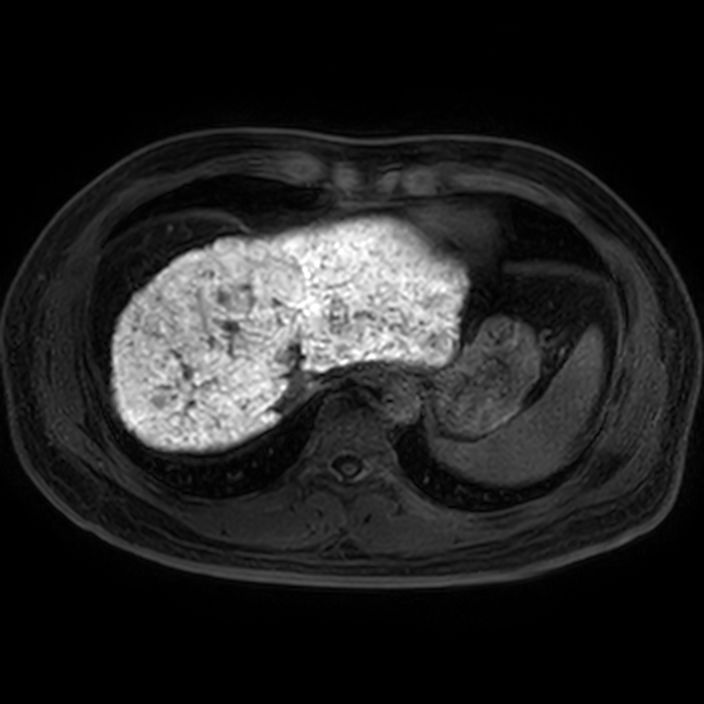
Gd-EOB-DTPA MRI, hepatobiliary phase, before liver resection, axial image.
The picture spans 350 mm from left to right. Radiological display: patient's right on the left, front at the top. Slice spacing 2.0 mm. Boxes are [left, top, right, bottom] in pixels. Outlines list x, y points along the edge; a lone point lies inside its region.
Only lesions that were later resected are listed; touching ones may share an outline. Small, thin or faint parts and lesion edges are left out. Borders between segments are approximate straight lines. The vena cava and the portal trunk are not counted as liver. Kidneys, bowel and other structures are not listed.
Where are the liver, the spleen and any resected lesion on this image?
The liver occupies outline 366,218 395,220 411,228 432,254 451,256 463,264 467,295 459,308 455,345 443,363 378,357 314,371 304,367 298,349 295,363 283,376 281,395 269,406 273,421 227,445 160,447 144,441 124,421 112,383 114,334 122,314 162,270 218,240 273,240. Spleen: outline 590,332 601,344 595,395 549,471 529,479 484,479 442,455 442,440 477,444 535,408 580,338.
No lesion that was later resected is cut by this slice.